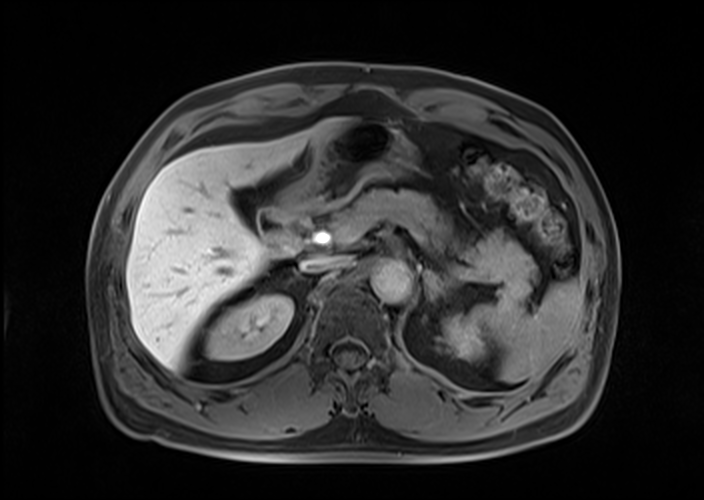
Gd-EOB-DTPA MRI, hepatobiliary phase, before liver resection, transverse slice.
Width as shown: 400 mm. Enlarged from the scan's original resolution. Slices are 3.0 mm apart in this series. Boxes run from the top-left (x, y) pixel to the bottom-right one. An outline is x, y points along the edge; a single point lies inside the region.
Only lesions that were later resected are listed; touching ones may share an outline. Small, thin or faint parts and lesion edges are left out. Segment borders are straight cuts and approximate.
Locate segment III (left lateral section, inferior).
Outline 334,116 355,116 355,119 338,129 327,143 319,147 308,145 300,153 296,134 309,130 324,118 333,118.
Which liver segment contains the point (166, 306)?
Segment VI (right posterior section, inferior).
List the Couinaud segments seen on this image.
Segments III, IV, V and VI.